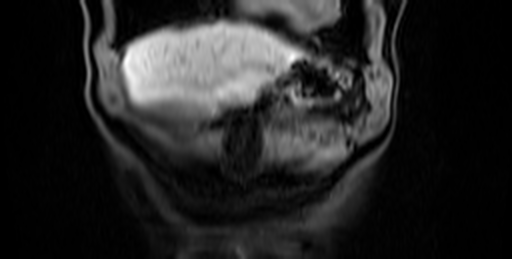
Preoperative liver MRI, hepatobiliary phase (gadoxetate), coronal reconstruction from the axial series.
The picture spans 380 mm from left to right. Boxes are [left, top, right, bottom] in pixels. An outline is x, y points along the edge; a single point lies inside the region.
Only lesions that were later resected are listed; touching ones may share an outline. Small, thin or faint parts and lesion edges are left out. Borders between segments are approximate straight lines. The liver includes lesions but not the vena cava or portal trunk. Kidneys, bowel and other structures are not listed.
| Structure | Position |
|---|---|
| liver | outline 199,24 252,24 254,28 264,28 285,45 299,49 303,55 286,64 272,80 265,80 248,100 221,100 215,112 204,112 186,100 136,104 128,91 122,67 130,45 161,28 179,32 181,28 197,28 |
No lesion that was later resected is cut by this slice.